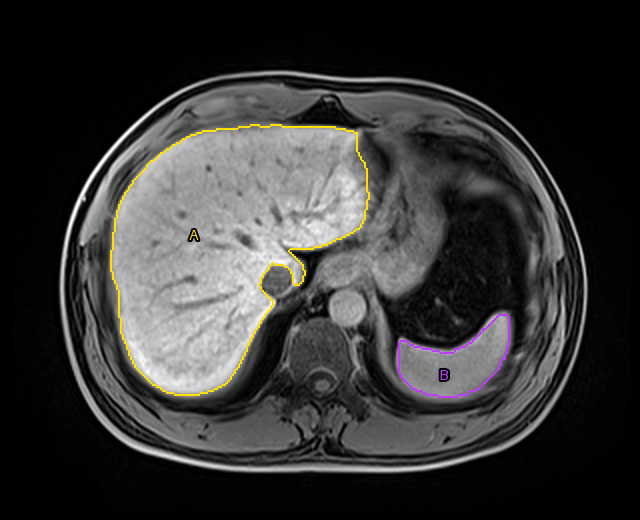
Gadoxetic acid (Gd-EOB-DTPA) enhanced liver MRI, hepatobiliary phase, axial image, with regions outlined and lettered.
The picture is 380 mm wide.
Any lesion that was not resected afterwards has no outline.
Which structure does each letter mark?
A: liver
B: spleen